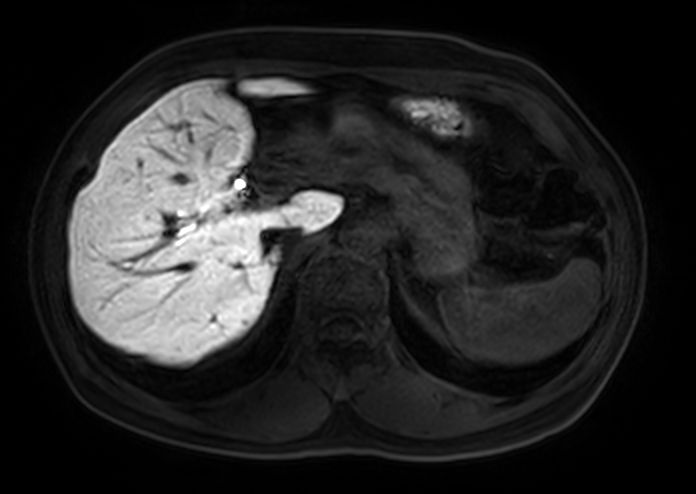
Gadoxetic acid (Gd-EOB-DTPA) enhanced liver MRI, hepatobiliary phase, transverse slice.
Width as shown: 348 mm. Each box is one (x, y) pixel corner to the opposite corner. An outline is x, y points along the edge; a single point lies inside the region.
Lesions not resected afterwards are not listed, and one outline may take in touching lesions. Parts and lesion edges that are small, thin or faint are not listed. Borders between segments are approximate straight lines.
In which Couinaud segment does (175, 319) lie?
Segment VII.
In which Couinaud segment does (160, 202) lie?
Segment VIII.
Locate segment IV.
Outline 194,80 225,82 221,91 237,98 249,114 251,145 245,159 235,169 162,97 170,90.
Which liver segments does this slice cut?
Segments I, III, IV, VII and VIII.
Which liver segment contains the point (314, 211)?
Segment I.